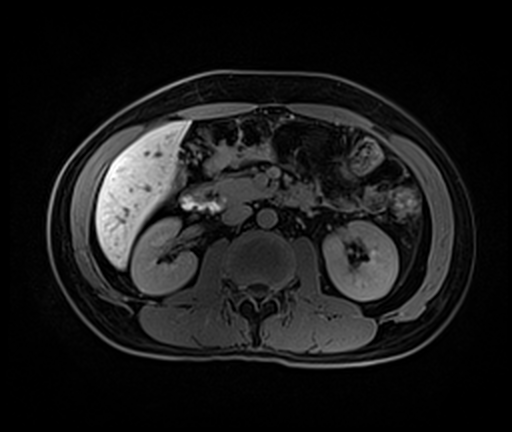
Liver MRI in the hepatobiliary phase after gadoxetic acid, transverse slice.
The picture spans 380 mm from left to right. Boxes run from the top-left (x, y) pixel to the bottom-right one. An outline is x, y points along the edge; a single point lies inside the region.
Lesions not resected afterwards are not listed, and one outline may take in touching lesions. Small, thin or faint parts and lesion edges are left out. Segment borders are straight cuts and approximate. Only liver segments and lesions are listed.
Findings:
- S5: outline 170,122 185,122 187,129 179,142 171,185 167,193 157,200 153,209 138,211 98,203 102,184 112,162 136,140
- S6: outline 98,204 149,212 129,246 127,261 123,267 114,265 100,245 96,229